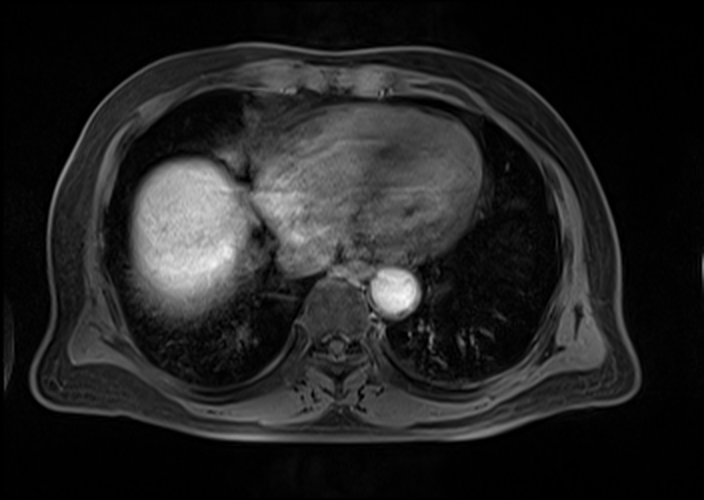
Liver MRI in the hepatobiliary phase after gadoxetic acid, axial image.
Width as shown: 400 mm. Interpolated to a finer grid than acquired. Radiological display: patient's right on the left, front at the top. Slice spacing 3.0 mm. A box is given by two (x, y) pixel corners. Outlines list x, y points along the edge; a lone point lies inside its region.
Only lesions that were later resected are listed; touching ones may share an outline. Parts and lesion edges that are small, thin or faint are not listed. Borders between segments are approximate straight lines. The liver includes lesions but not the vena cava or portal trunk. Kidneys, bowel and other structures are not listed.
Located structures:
- Liver: outline (180, 160) (199, 160) (227, 174) (241, 198) (247, 220) (247, 239) (233, 293) (209, 313) (197, 317) (162, 313) (146, 297) (130, 267) (132, 206) (142, 182) (158, 166)